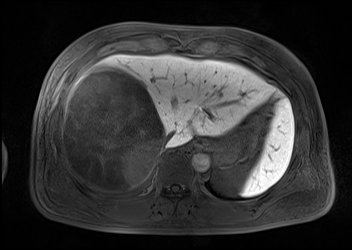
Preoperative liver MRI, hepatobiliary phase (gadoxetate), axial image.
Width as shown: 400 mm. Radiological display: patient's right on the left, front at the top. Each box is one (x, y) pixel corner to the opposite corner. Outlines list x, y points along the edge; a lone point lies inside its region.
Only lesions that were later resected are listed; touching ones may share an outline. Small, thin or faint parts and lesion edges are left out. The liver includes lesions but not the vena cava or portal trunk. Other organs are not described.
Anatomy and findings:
- Liver: outline 115,54 219,60 243,65 257,73 290,101 294,136 291,158 282,176 262,193 250,197 239,194 262,156 274,115 273,93 218,136 201,136 193,131 186,142 166,147 176,132 170,132 142,184 117,192 102,192 88,186 73,171 63,148 66,101 71,87 84,72
- Spleen: outline 246,166 246,172 243,182 236,192 221,189 216,184 215,176 218,171 223,173 224,171 230,171
- Liver lesion: outline 99,66 116,66 142,80 154,101 164,126 165,141 155,159 151,173 142,184 124,191 102,192 84,183 70,165 63,148 62,133 66,105 79,80; 146 mm across on this slice; darker than the surrounding parenchyma